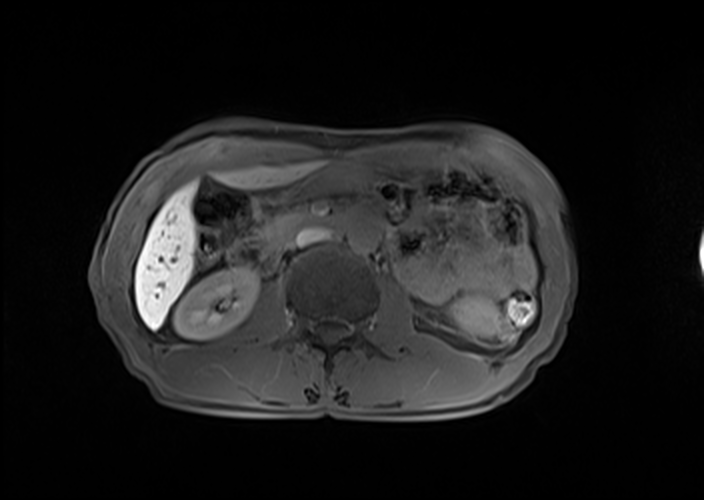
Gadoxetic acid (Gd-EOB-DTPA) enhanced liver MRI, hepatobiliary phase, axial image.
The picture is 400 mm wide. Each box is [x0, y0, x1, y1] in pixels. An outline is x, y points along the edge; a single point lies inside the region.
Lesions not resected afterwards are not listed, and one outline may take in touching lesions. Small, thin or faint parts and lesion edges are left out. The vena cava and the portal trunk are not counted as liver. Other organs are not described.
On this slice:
- Liver: outline 196,176 199,176 199,187 191,200 191,215 195,218 193,277 179,292 179,297 169,304 165,321 157,329 150,329 136,305 136,264 160,208 and outline 320,160 329,161 323,167 310,171 297,179 292,179 285,185 272,185 271,187 238,187 236,185 230,187 216,179 216,174 220,170 251,168 252,166 287,166 288,164 293,166 294,164 319,162
- Right paraspinal muscle group (erector spinae): outline 262,348 307,354 319,366 321,387 306,389 301,405 269,399 216,399 180,381 170,365 176,354 198,350 247,352
- Left paraspinal muscle group (erector spinae): outline 374,352 424,362 453,360 475,364 483,370 483,381 473,391 447,403 350,403 346,392 334,381 336,360
No lesion that was later resected is cut by this slice.